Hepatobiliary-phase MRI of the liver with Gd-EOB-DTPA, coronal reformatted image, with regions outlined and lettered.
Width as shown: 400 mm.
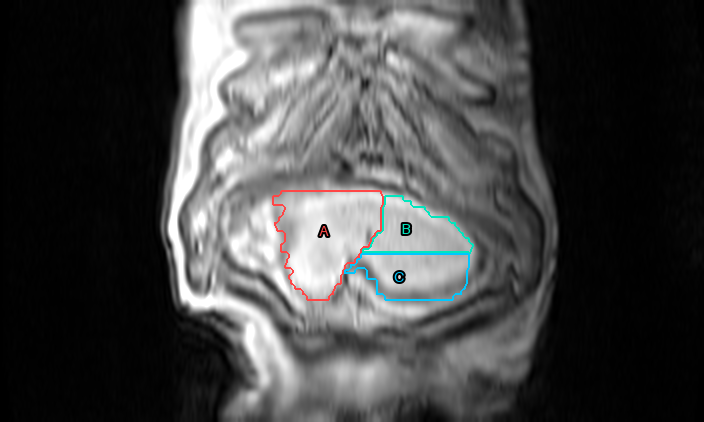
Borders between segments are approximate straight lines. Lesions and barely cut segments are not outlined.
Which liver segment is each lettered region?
A: Couinaud segment IV
B: Couinaud segment II
C: Couinaud segment III